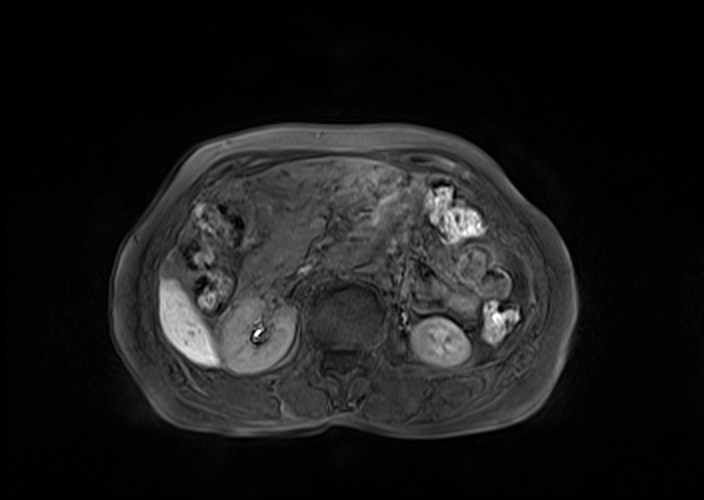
Gd-EOB-DTPA MRI, hepatobiliary phase, before liver resection, transverse slice.
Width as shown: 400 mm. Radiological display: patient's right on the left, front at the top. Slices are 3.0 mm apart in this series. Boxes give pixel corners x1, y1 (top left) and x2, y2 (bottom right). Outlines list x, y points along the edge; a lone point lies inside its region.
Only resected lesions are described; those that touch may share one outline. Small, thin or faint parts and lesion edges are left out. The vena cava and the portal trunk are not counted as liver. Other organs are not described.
The liver occupies outline 176,248 181,250 185,262 185,277 175,279 183,286 189,303 211,334 219,360 215,367 190,359 172,345 160,319 160,268. Right paraspinal muscle group (erector spinae): (304, 394). Left paraspinal muscle group (erector spinae): (390, 391). The lesion occupies x1=160 y1=248 x2=185 y2=277, measuring 19 mm on this slice, hypointense relative to the liver.